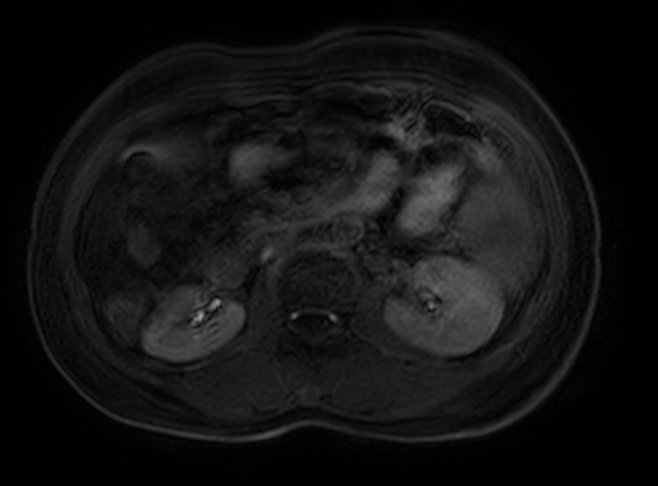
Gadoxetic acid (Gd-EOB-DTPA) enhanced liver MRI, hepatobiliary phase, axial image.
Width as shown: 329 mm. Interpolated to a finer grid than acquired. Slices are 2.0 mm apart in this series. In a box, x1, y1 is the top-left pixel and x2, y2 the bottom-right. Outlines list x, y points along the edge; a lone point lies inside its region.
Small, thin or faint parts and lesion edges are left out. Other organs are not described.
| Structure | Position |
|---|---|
| spleen | outline 490,184 513,190 531,212 537,257 531,273 519,281 500,277 480,257 462,227 466,204 |